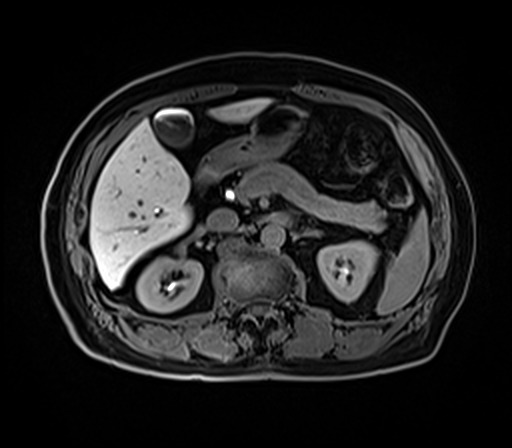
Hepatobiliary-phase MRI of the liver with Gd-EOB-DTPA, transverse slice.
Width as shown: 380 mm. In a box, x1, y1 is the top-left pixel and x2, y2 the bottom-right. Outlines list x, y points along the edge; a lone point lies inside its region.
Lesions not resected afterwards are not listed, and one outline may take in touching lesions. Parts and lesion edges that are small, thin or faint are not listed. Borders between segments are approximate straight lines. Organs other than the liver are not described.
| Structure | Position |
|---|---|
| segment 3 | outline 254,98 267,98 269,103 249,119 224,121 212,115 214,108 |
| segment 5 | outline 144,120 147,120 159,145 181,164 187,174 189,189 183,202 187,213 92,209 94,192 108,160 130,132 |
| segment 6 | outline 92,210 187,214 189,223 181,233 138,255 125,270 119,285 108,287 100,275 90,245 |
No lesion that was later resected is cut by this slice.